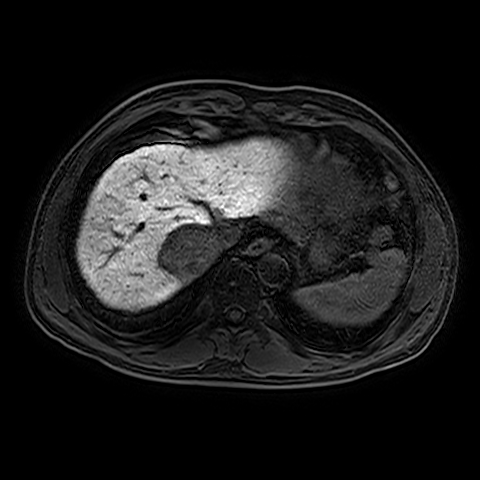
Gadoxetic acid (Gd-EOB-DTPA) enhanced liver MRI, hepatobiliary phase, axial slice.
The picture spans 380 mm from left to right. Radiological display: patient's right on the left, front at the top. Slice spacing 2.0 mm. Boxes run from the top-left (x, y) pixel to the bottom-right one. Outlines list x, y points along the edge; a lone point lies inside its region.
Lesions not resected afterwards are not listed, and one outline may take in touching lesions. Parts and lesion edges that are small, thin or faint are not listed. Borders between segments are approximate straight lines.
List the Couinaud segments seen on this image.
Segments II, IV, VII and VIII.
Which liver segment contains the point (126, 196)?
Segment VIII.
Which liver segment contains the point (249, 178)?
Segment II.
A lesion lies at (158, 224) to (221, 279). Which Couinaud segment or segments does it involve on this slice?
Segment VII, partly also segment VIII.
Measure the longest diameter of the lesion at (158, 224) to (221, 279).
About 54 mm.
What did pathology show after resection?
Hepatocellular carcinoma.